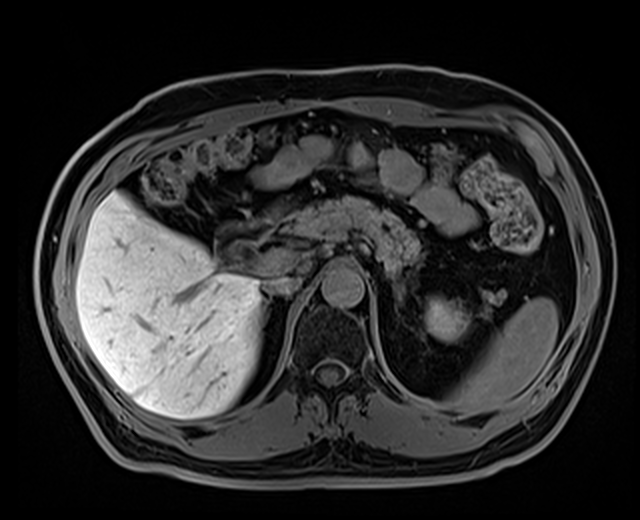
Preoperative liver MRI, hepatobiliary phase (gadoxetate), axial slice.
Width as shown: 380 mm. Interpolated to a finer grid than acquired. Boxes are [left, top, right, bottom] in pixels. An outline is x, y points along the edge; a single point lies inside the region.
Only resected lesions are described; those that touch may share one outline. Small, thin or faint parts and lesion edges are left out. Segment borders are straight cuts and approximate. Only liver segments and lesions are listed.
Located structures:
- Segment V: outline 114,192 125,198 142,216 201,246 216,274 253,280 257,284 259,301 90,347 78,315 76,282 92,214
- Segment VI: outline 254,302 259,302 259,337 253,369 237,397 225,409 211,415 170,417 142,407 131,393 114,381 92,349
No resected lesion lies on this slice.